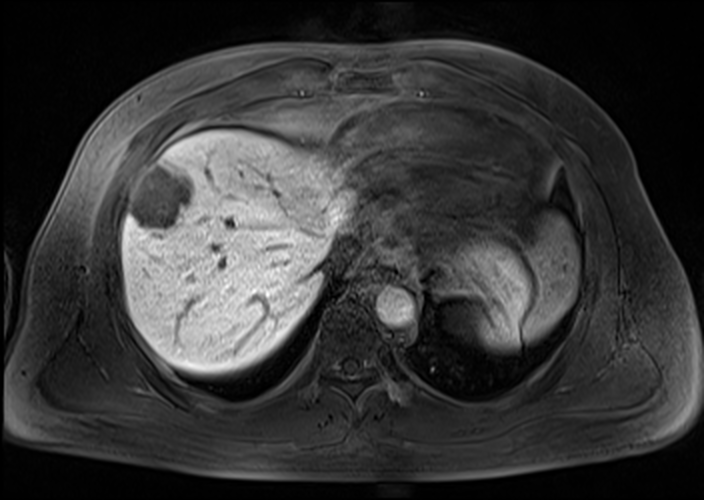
Gadoxetic acid (Gd-EOB-DTPA) enhanced liver MRI, hepatobiliary phase, axial image.
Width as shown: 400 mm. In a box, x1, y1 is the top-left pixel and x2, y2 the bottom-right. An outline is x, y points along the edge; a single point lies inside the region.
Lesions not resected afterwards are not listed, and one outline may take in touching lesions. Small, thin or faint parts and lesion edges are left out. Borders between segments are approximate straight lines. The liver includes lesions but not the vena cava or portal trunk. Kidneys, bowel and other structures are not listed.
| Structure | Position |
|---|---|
| liver | box x1=122 y1=130 x2=357 y2=369 and point (487, 268) |
| lesion | x1=130 y1=164 x2=193 y2=229; located in segment VIII; 42 mm across on this slice; hypointense to the surrounding liver |